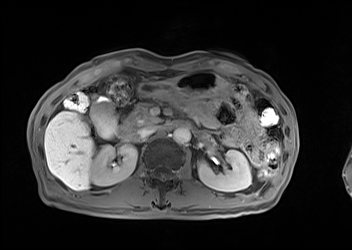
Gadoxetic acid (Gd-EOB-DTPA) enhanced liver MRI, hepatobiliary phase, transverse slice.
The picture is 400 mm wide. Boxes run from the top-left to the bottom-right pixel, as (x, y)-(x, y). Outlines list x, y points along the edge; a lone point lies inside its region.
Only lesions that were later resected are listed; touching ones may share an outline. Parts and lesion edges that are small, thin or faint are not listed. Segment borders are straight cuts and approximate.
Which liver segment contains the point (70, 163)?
Segment VI.
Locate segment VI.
(45, 142)-(93, 190).
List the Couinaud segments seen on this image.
Segments V and VI.
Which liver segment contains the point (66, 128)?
Segment V.